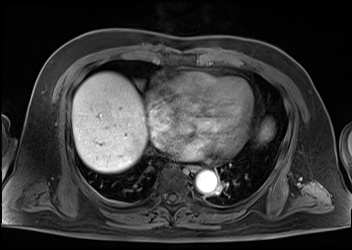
Preoperative liver MRI, hepatobiliary phase (gadoxetate), transverse slice.
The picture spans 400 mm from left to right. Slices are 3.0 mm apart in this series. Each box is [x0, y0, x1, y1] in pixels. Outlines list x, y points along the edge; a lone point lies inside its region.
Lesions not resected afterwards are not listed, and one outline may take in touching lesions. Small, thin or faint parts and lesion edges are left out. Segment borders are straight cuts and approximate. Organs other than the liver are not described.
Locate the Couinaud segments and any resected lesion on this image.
Segment IV is seen at outline 101,73 117,75 128,83 137,94 142,111 142,118 82,86 85,81. Segment VII is seen at outline 136,151 139,151 139,152 135,160 120,171 100,171 88,166 82,160 84,157. Segment VIII lies at outline 80,87 142,119 142,123 146,129 146,137 140,150 83,157 80,156 73,135 73,100.
This slice passes through no resected lesion.